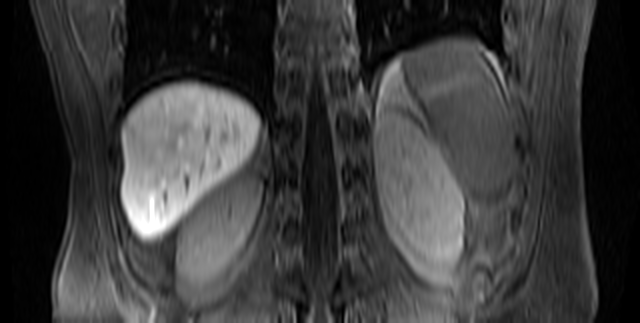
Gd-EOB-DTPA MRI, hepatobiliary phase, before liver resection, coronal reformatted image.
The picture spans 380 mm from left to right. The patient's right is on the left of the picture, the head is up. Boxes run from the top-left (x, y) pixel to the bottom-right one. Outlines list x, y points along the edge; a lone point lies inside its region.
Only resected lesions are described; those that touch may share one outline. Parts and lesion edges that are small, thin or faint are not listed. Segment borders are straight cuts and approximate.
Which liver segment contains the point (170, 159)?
Segment VI (right posterior section, inferior).
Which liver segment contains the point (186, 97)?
Segment VII (right posterior section, superior).
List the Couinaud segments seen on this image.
Segments VI and VII.
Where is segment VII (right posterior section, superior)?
Outline 177,82 198,82 201,87 214,87 217,92 230,92 232,97 240,97 243,103 247,103 251,111 134,111 138,103 142,103 145,97 150,96 151,92 158,92 161,87 174,87.